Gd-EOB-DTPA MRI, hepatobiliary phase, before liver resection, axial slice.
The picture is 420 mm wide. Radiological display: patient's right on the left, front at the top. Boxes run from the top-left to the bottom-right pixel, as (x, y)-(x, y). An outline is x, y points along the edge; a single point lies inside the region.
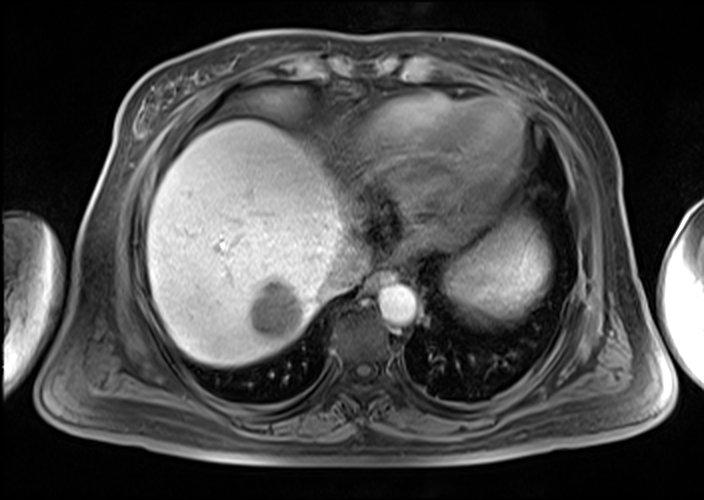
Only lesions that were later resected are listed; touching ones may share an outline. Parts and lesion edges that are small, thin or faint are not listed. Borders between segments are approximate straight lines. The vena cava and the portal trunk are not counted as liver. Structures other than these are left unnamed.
{"liver": "outline (244, 116) (261, 118) (282, 134) (293, 136) (313, 158) (331, 190) (337, 229) (331, 249) (325, 252) (313, 309) (301, 329) (253, 359) (228, 365) (200, 359) (188, 353) (172, 337) (164, 312) (154, 299) (148, 269) (148, 228) (154, 194) (172, 162) (180, 157) (192, 140) (212, 126) and outline (512, 224) (537, 228) (545, 244) (547, 271) (535, 297) (517, 309) (486, 309) (460, 297) (452, 287) (454, 274)", "focal liver lesion": "outline (264, 282) (283, 282) (301, 304) (299, 321) (289, 335) (266, 337) (250, 325) (250, 306) (260, 295); lying in Couinaud segment VII; 35 mm across on this slice; darker than the surrounding parenchyma"}